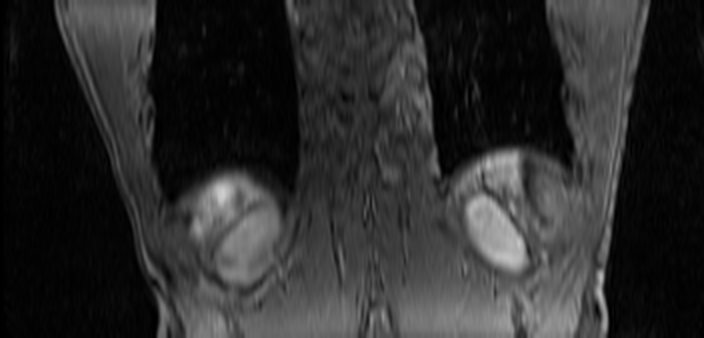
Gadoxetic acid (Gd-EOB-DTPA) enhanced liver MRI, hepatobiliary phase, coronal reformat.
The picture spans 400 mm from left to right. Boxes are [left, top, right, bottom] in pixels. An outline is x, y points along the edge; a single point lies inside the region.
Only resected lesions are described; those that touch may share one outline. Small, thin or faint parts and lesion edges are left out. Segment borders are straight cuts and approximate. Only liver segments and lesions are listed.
Couinaud segment VI is seen at outline 205,184 265,185 267,194 257,194 248,205 237,205 229,212 228,221 217,221 204,237 193,237 188,228 206,212 196,205 181,205 180,202 188,201 192,191 200,190. Couinaud segment VII lies at outline 215,174 256,174 259,180 265,180 265,184 207,184 206,180 212,180.
This slice passes through no resected lesion.